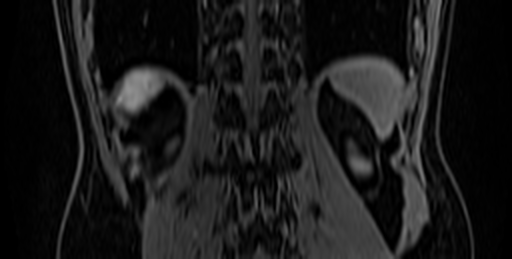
Liver MRI in the hepatobiliary phase after gadoxetic acid, coronal reconstruction from the axial series.
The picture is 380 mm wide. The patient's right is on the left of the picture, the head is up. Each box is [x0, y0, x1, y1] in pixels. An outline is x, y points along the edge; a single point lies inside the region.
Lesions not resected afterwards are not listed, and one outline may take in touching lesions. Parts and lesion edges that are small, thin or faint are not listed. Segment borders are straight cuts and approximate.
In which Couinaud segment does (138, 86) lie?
Segment 7.
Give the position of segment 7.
Outline 133,73 144,73 151,81 157,83 153,91 143,98 141,104 137,104 135,108 130,108 120,98 128,78.
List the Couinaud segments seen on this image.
Segment 7.